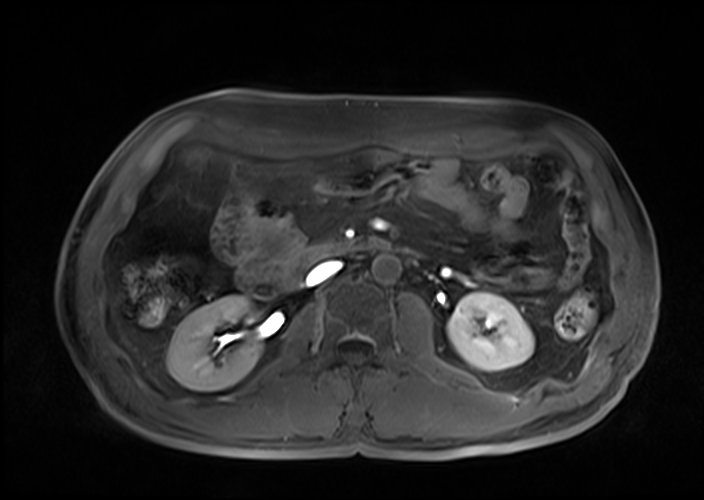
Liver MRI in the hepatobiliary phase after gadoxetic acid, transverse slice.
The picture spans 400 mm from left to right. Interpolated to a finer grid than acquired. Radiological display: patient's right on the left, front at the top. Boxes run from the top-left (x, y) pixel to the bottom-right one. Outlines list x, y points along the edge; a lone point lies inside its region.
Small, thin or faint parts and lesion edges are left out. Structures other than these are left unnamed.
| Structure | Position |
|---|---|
| right paraspinal muscle group | (194, 376) to (349, 437) |
| left paraspinal muscle group | (362, 376) to (517, 437) |